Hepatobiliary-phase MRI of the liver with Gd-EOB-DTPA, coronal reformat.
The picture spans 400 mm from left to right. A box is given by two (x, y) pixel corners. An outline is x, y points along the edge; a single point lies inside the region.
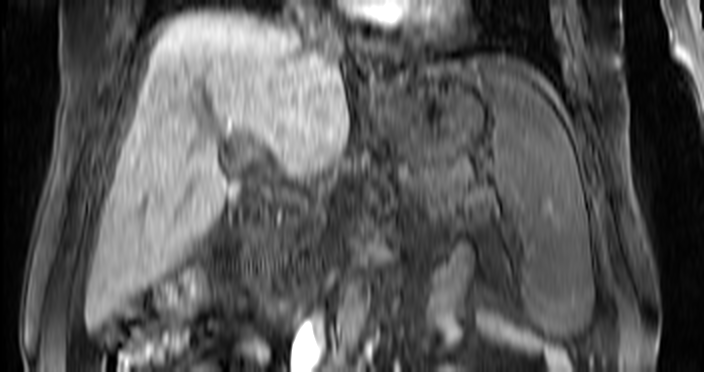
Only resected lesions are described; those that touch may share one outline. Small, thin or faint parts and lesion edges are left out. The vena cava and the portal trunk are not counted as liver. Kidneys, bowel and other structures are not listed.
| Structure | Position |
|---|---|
| liver | outline (191, 6) (240, 6) (290, 29) (301, 52) (333, 59) (349, 117) (343, 161) (322, 173) (291, 173) (264, 138) (217, 127) (225, 135) (219, 161) (245, 190) (234, 202) (226, 192) (207, 236) (189, 243) (170, 272) (113, 307) (87, 336) (84, 303) (104, 204) (148, 59) (164, 24) |
| spleen | outline (489, 70) (510, 70) (513, 76) (528, 81) (567, 135) (583, 199) (587, 265) (593, 280) (589, 318) (574, 336) (551, 336) (543, 330) (522, 294) (522, 268) (532, 251) (530, 239) (524, 236) (496, 178) (496, 106) (488, 85) |
This slice passes through no resected lesion.